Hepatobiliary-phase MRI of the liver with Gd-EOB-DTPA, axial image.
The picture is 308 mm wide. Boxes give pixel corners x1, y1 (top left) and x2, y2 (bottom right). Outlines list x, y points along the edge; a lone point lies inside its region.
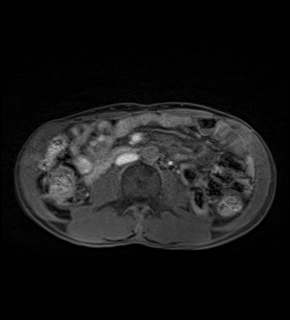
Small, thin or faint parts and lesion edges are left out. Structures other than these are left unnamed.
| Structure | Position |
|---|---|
| right back muscle group (paraspinal) | outline 103,212 113,212 117,217 123,217 127,214 131,216 134,220 134,228 130,230 131,233 116,239 103,238 101,240 93,240 72,235 68,231 68,225 77,217 88,213 |
| left back muscle group (paraspinal) | outline 164,212 168,212 178,220 205,227 210,232 209,239 205,242 189,244 177,244 172,241 163,242 152,239 148,235 149,231 145,226 145,222 151,217 161,220 |